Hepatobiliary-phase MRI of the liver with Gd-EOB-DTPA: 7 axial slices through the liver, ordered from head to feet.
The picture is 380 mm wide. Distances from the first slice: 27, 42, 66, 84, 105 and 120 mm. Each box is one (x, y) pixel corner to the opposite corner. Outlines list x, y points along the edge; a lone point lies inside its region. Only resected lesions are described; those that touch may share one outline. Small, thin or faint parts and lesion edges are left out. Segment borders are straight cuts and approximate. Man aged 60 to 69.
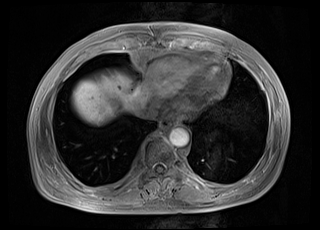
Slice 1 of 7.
Seen here: Couinaud segments IV, VII and VIII.
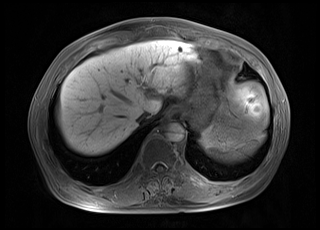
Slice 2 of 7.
Seen here: Couinaud segments I, II, IV, VII and VIII.
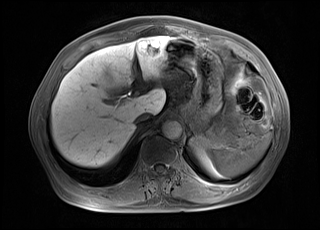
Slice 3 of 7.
Seen here: Couinaud segments I, III, IV, VII and VIII. Focal liver lesion at (138, 38) to (160, 57), lying in Couinaud segment III, longest diameter 30 mm here.
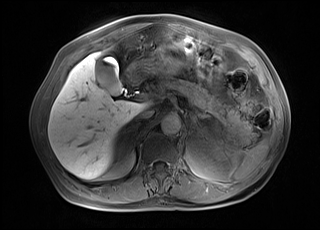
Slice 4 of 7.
Seen here: Couinaud segments V and VI.
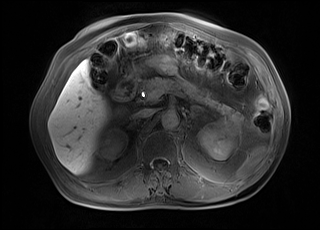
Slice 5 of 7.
Seen here: Couinaud segments V and VI.
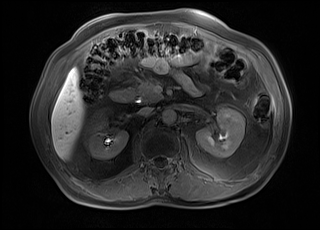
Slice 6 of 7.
Seen here: Couinaud segments V and VI.
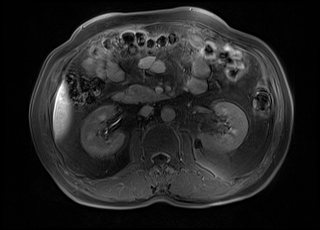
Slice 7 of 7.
Seen here: the liver.
Impression: focal liver lesion in Couinaud segment III, up to 31 mm across; later resected. Pathology after resection: hepatocellular carcinoma.